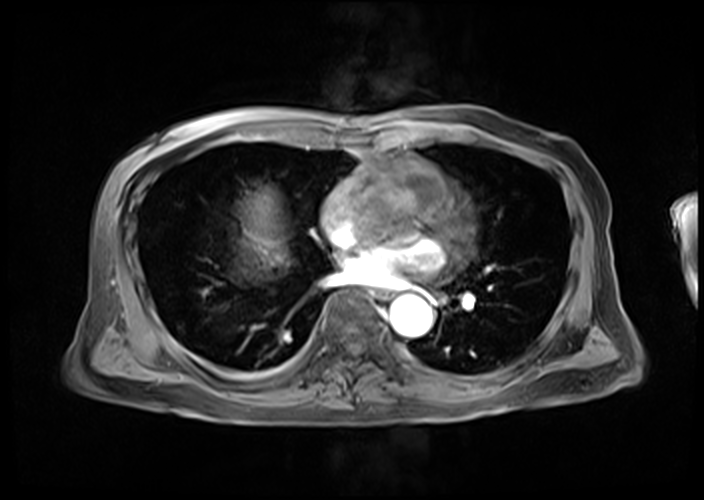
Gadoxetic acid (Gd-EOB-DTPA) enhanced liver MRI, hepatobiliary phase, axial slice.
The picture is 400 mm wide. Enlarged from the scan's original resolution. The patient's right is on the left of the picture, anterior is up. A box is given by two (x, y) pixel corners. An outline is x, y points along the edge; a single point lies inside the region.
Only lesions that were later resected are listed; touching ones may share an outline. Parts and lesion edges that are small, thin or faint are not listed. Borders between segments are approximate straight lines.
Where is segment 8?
Outline (260, 184) (273, 184) (289, 206) (289, 235) (285, 240) (289, 267) (277, 279) (267, 281) (246, 277) (240, 269) (240, 222) (236, 217) (236, 208).
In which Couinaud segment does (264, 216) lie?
Segment 8.
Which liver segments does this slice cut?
Segment 8.